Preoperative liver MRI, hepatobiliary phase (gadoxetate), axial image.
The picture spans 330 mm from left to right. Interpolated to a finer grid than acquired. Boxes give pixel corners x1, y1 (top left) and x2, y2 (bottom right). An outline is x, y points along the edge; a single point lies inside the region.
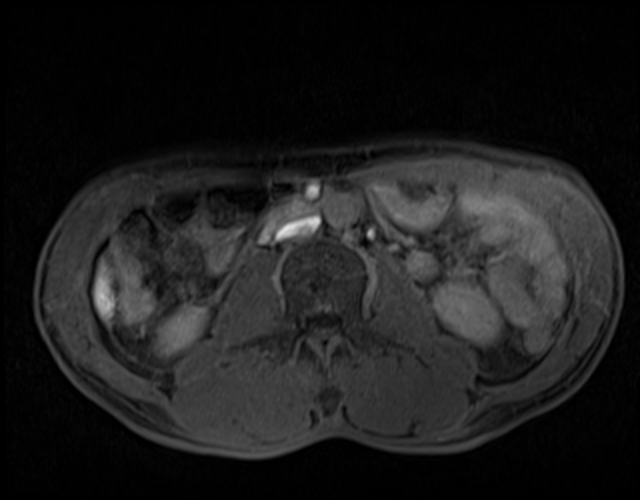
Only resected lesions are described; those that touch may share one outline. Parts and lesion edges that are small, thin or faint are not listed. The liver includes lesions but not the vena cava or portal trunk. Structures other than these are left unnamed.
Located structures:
- Liver: x1=92 y1=256 x2=113 y2=321
- Right paraspinal muscle group (erector spinae): (251, 398)
- Left paraspinal muscle group (erector spinae): (385, 395)
This slice passes through no resected lesion.